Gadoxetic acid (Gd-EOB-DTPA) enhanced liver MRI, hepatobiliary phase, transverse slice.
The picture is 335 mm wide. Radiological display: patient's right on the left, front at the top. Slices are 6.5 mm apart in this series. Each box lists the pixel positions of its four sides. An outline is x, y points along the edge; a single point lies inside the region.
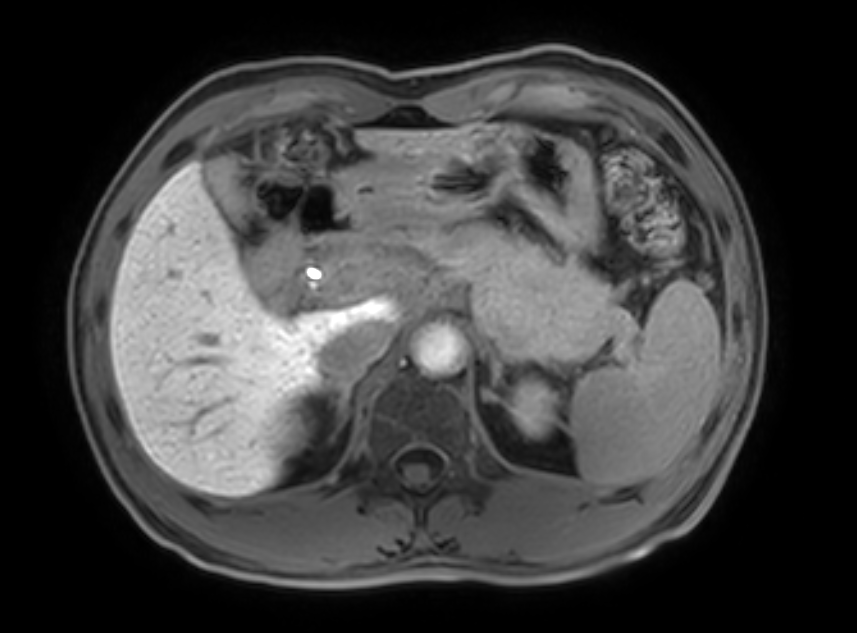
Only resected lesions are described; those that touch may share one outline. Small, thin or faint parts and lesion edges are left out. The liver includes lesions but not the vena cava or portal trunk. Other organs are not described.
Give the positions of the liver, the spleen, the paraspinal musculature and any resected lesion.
The liver lies at outline (188, 170) (201, 174) (203, 191) (220, 220) (241, 285) (271, 321) (288, 325) (312, 315) (329, 317) (340, 308) (374, 298) (396, 310) (389, 321) (347, 322) (312, 349) (309, 378) (279, 399) (262, 422) (258, 446) (268, 474) (260, 485) (241, 494) (197, 492) (162, 472) (128, 430) (113, 375) (109, 314) (123, 248) (156, 197) and point (378, 142). The spleen is seen at outline (675, 285) (697, 288) (712, 319) (712, 377) (705, 411) (678, 454) (654, 473) (644, 473) (635, 481) (587, 483) (574, 468) (575, 381) (593, 370) (627, 370) (632, 362) (639, 362) (651, 316). The right paraspinal musculature is seen at (329, 531). The left paraspinal musculature occupies outline (500, 487) (529, 500) (564, 506) (598, 507) (637, 499) (641, 513) (623, 532) (551, 559) (515, 552) (503, 559) (471, 558) (462, 553) (453, 533) (438, 536) (430, 528) (431, 512) (443, 497) (459, 496) (461, 509) (479, 518).
No resected lesion lies on this slice.